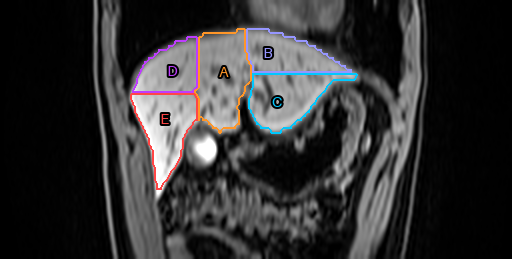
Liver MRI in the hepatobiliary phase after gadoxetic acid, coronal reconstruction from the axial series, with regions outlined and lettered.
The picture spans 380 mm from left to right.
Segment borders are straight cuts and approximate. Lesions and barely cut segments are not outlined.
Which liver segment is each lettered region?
A: segment IV (left medial section)
B: segment II (left lateral section, superior)
C: segment III (left lateral section, inferior)
D: segment VIII (right anterior section, superior)
E: segment V (right anterior section, inferior)